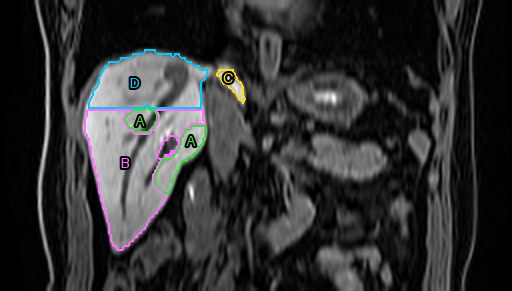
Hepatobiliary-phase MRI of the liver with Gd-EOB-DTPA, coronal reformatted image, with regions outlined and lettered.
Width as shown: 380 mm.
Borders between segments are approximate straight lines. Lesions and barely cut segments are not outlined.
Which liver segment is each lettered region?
A: S5
B: S6
C: S1
D: S7